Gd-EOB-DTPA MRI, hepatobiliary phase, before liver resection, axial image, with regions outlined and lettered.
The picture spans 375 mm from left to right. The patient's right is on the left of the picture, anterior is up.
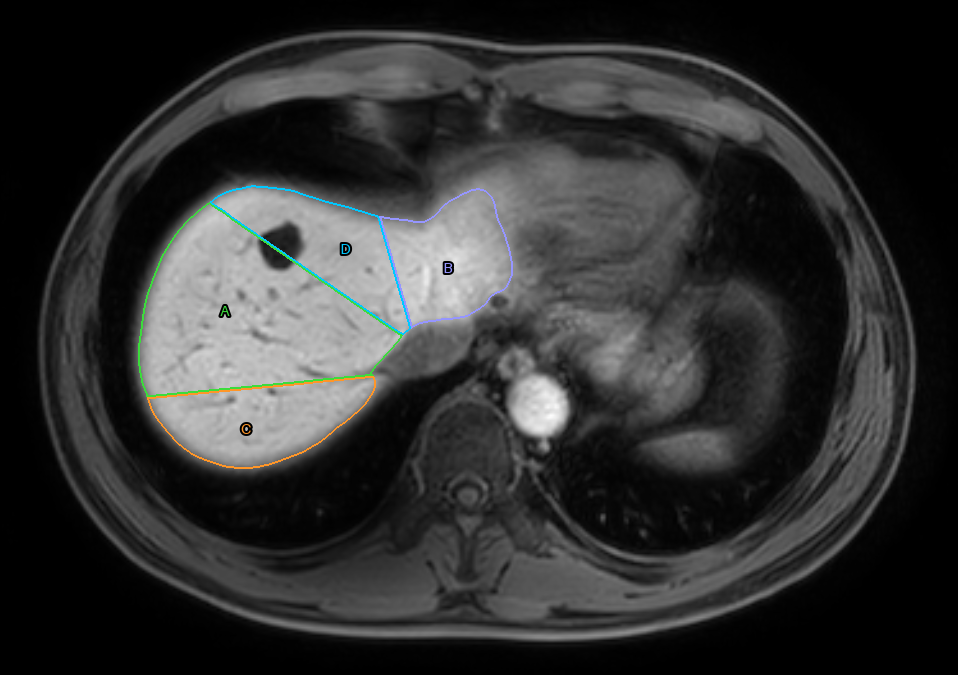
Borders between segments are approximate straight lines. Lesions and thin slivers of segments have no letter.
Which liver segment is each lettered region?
A: Couinaud segment VIII
B: Couinaud segment II
C: Couinaud segment VII
D: Couinaud segment IV